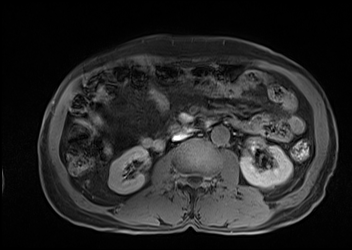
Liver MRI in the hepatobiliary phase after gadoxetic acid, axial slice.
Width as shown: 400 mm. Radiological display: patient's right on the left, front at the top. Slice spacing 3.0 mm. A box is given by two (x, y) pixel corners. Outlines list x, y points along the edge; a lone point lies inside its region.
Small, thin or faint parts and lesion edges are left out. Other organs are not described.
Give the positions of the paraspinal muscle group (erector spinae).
Right paraspinal muscle group (erector spinae): (117, 192)-(186, 224). Left paraspinal muscle group (erector spinae): (195, 187)-(267, 228).